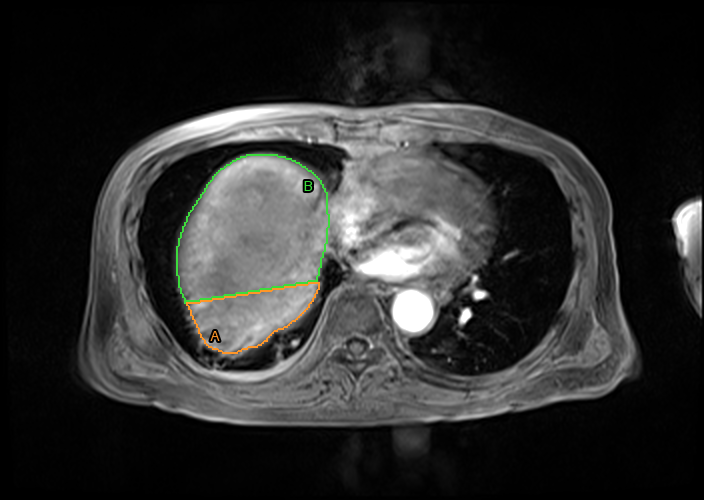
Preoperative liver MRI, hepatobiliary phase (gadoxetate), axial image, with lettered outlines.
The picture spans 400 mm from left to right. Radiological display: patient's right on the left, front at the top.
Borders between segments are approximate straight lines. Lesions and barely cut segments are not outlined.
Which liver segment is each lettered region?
A: segment VII (right posterior section, superior)
B: segment VIII (right anterior section, superior)